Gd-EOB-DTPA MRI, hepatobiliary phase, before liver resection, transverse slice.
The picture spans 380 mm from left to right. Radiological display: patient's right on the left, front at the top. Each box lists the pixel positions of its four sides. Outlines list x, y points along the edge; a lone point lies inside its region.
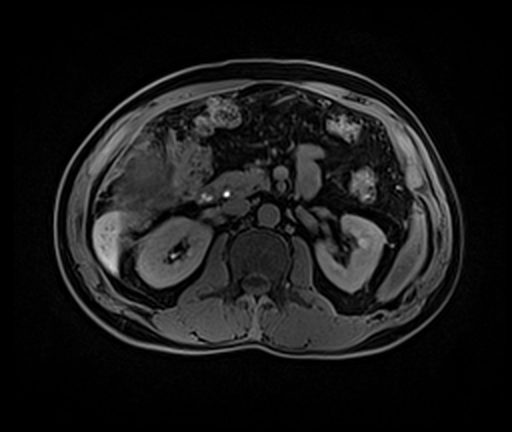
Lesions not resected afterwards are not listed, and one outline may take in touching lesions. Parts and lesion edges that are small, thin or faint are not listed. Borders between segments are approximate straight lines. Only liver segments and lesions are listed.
{"segment V": "left=92, top=150, right=175, bottom=233", "segment VI": "left=92, top=234, right=125, bottom=277", "focal liver lesion": "left=114, top=150, right=175, bottom=207; in segment V; measuring 53 mm on this slice; hypointense to the surrounding liver"}